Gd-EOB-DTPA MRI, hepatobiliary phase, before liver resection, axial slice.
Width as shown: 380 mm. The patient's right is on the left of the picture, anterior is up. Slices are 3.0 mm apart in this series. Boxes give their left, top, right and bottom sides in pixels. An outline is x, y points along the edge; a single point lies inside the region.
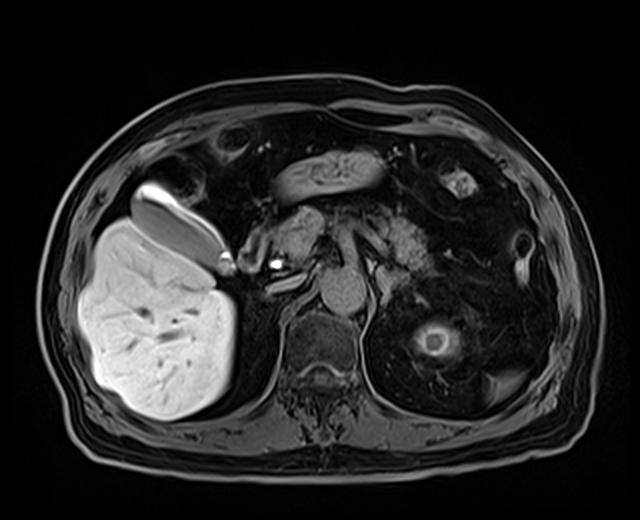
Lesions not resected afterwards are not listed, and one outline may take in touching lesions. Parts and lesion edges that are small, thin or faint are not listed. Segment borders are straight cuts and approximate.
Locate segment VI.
Outline (78, 318) (233, 318) (231, 383) (219, 399) (183, 419) (152, 419) (128, 407) (115, 391) (98, 387) (90, 369) (88, 342) (78, 331).
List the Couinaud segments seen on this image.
Segments V and VI.
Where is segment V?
Outline (122, 216) (127, 216) (156, 242) (205, 270) (217, 289) (231, 298) (233, 317) (78, 317) (78, 300) (90, 277) (92, 258) (102, 232) (110, 222).
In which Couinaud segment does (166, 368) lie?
Segment VI.
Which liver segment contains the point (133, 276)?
Segment V.